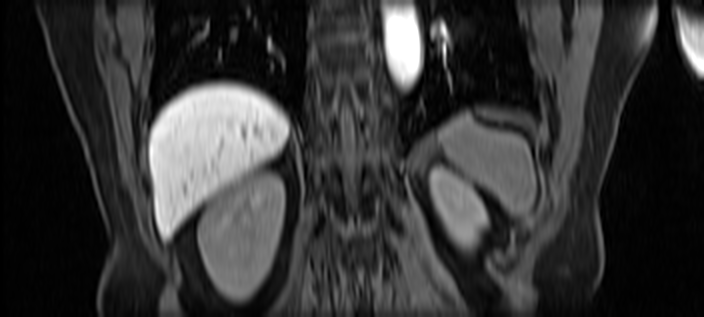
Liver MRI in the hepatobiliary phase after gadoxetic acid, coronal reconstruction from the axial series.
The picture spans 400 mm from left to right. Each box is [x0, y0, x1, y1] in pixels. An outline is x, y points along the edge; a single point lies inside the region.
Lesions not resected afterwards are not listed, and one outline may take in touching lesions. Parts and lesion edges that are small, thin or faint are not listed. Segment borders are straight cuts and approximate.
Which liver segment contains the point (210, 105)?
Couinaud segment VII.
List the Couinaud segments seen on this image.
Couinaud segments VI and VII.
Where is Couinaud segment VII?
Outline 198,85 243,85 245,90 254,90 277,107 287,126 156,125 171,100 177,100 187,90 196,90.
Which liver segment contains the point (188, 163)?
Couinaud segment VI.